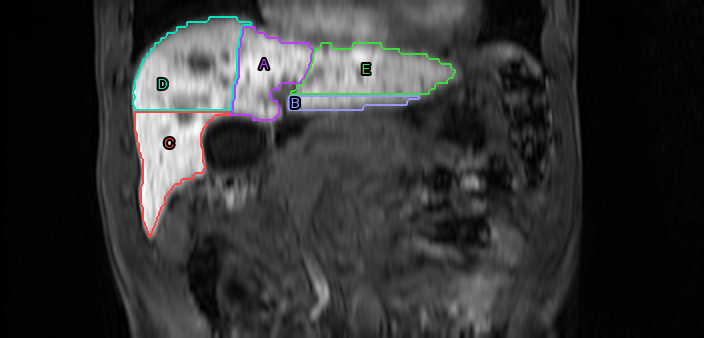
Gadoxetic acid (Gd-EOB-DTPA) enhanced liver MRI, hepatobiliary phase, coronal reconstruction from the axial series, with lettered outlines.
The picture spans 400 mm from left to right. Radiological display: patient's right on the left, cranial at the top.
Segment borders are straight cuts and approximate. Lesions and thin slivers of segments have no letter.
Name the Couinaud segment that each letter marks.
A: S4
B: S3
C: S5
D: S8
E: S2